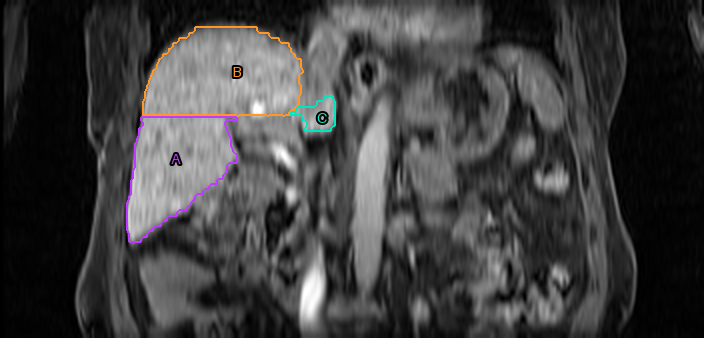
Gadoxetic acid (Gd-EOB-DTPA) enhanced liver MRI, hepatobiliary phase, coronal reformatted image, with regions outlined and lettered.
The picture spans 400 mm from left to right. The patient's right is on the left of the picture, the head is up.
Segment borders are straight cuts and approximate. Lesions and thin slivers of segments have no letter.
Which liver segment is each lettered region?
A: segment V
B: segment VIII
C: segment I